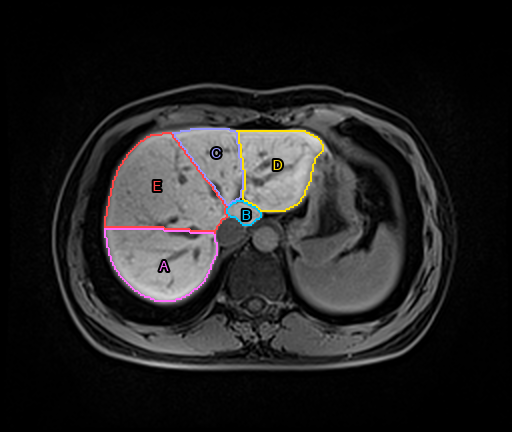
Liver MRI in the hepatobiliary phase after gadoxetic acid, axial slice, with lettered outlines.
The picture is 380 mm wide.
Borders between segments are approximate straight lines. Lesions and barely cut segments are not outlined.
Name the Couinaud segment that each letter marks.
A: segment VII (right posterior section, superior)
B: segment I (caudate lobe)
C: segment IV (left medial section)
D: segment II (left lateral section, superior)
E: segment VIII (right anterior section, superior)